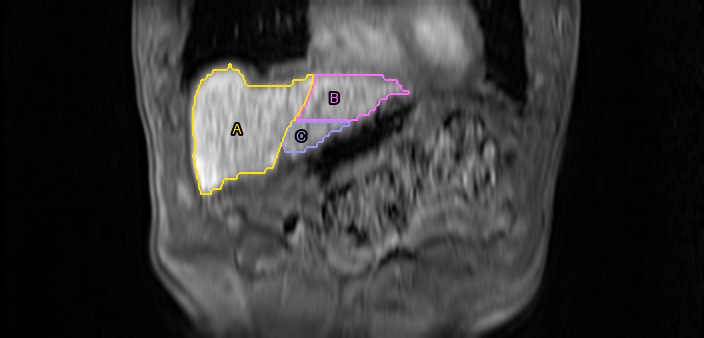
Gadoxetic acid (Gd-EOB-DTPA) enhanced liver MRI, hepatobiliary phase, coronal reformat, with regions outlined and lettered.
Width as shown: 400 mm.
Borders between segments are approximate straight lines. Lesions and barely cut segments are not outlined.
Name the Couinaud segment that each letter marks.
A: segment 4
B: segment 2
C: segment 3